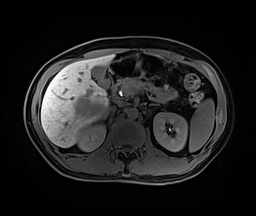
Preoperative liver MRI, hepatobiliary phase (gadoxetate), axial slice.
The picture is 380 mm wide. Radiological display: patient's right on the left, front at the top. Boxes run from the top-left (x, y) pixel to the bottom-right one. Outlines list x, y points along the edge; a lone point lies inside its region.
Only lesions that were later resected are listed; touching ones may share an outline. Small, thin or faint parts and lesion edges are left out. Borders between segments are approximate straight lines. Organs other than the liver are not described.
{"S4": "outline 108,55 113,55 113,57 105,65 94,65 91,60 91,59", "S5": "outline 83,60 91,61 93,66 90,69 90,77 99,87 104,90 106,98 106,106 45,99 45,93 54,77 68,65", "S6": "outline 43,99 106,107 106,109 105,113 102,116 87,123 79,129 75,142 73,144 63,147 54,143 48,137 43,128 41,121 41,109", "liver lesion": "outline 81,95 92,95 95,97 99,97 103,99 103,109 96,115 92,115 88,117 78,116 75,113 74,105 76,100; lying in S5 and S6; longest diameter 48 mm here; darker than the surrounding parenchyma"}